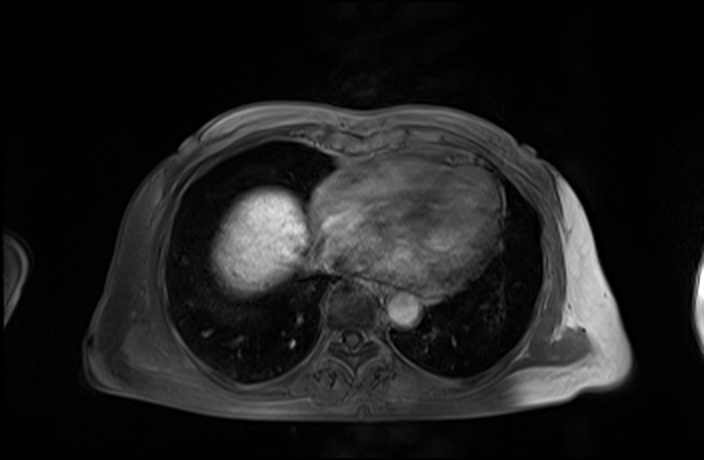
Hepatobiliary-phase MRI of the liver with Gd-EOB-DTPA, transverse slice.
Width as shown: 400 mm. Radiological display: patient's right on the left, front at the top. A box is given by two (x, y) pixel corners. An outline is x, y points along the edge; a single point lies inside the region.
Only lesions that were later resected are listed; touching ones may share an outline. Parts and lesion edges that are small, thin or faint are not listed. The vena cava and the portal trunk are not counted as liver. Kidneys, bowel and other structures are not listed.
{"liver": "(218, 190)-(303, 285)"}
This slice passes through no resected lesion.